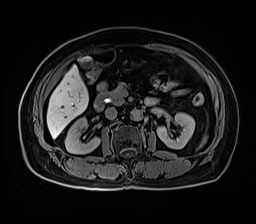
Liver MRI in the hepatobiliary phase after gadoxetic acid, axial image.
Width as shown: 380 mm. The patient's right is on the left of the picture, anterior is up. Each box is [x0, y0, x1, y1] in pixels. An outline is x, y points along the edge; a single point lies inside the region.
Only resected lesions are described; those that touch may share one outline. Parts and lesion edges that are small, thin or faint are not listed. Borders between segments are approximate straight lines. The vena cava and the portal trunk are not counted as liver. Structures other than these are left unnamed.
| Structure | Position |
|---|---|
| liver | outline 74,65 76,66 79,76 87,91 87,104 79,114 76,115 68,122 55,137 53,137 47,123 47,112 50,98 54,90 61,82 67,72 68,72 |
| spleen | outline 206,135 207,135 208,136 207,137 207,139 206,140 205,143 201,147 200,147 199,148 198,147 200,145 200,144 201,143 201,142 202,141 203,138 |
| right paraspinal muscle group | outline 71,157 83,159 90,164 105,165 112,162 124,167 125,171 118,174 114,179 106,179 98,175 96,175 95,178 83,177 72,172 67,166 67,161 |
| left paraspinal muscle group | outline 171,160 187,160 189,161 190,164 185,171 181,172 178,175 171,176 143,177 141,175 140,171 134,169 134,164 137,162 |